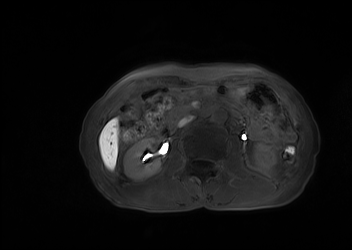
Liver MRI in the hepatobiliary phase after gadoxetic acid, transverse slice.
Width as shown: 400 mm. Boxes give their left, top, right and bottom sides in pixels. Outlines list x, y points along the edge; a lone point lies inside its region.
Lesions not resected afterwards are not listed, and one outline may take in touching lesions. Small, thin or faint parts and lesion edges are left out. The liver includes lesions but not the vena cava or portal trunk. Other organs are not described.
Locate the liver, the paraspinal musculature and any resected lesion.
Liver: outline (115, 118) (117, 123) (117, 152) (114, 167) (110, 169) (102, 156) (101, 134) (105, 126). The right paraspinal musculature is seen at (166, 191). The left paraspinal musculature lies at (245, 191).